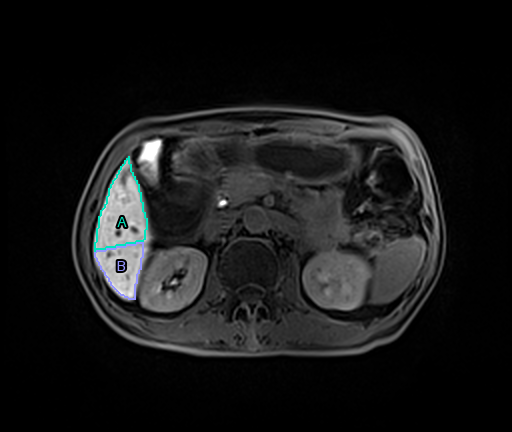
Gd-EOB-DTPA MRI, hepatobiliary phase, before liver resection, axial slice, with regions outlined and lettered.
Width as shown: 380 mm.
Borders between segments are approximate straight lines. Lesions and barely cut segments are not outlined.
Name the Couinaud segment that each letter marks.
A: segment V
B: segment VI